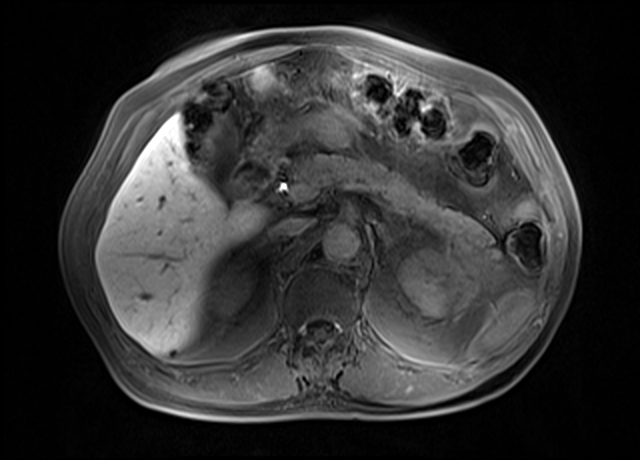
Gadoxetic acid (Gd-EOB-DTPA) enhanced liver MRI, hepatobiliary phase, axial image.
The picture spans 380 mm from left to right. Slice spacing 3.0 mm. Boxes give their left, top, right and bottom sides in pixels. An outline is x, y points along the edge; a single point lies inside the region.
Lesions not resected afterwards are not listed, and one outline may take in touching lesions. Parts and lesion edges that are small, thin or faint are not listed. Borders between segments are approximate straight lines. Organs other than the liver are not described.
Couinaud segment V is seen at outline (174, 116) (183, 132) (183, 151) (189, 171) (207, 184) (226, 208) (255, 208) (259, 212) (259, 221) (253, 229) (245, 233) (217, 235) (102, 233) (112, 200) (138, 156) (156, 132). Couinaud segment VI lies at outline (100, 234) (245, 235) (228, 243) (211, 260) (199, 296) (193, 335) (177, 349) (152, 353) (120, 325) (110, 307) (96, 267) (96, 246).